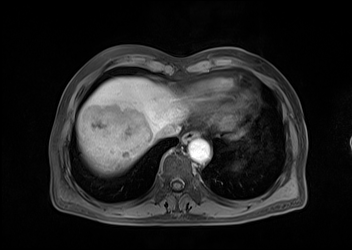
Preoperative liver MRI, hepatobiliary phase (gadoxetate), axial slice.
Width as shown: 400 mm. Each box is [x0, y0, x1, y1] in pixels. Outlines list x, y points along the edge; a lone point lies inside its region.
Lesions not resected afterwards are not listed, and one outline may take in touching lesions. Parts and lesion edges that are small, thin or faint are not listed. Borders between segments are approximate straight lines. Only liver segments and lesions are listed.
Segment 4 is seen at outline 118,78 142,78 166,88 176,97 179,103 184,103 178,119 165,124 110,81. Segment 7 is seen at outline 149,142 152,142 149,146 126,167 117,172 100,172 87,161 88,158. Segment 8: outline 105,82 111,82 164,124 154,135 152,141 99,154 86,159 76,133 76,121 85,102 95,90. The lesion is seen at outline 112,104 116,104 122,109 132,107 141,111 151,129 152,137 149,144 123,169 113,173 104,173 94,168 84,156 78,137 78,119 82,111 88,106 105,106, lying in segment 8, extending into segment 7, longest diameter 86 mm here.